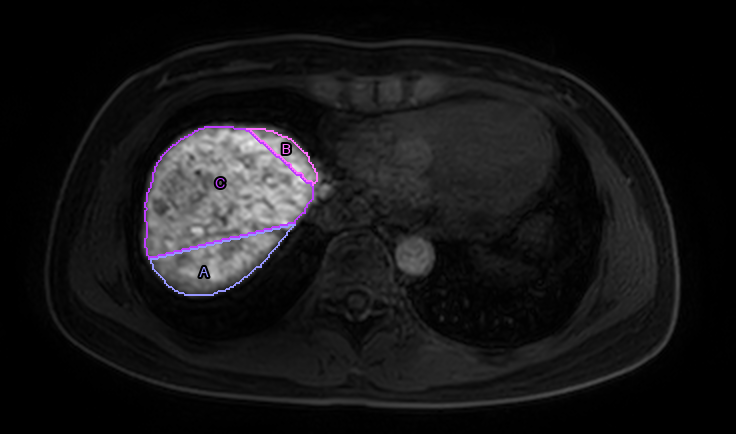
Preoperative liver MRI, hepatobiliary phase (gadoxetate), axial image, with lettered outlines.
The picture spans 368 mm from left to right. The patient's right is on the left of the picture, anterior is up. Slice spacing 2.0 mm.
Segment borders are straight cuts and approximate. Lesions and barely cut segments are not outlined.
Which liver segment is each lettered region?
A: segment VII
B: segment IV
C: segment VIII